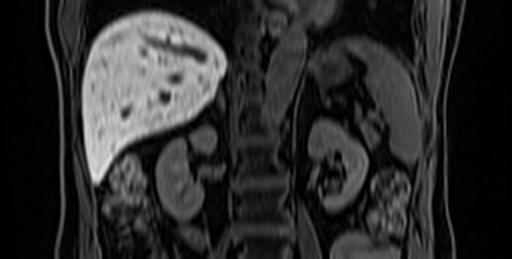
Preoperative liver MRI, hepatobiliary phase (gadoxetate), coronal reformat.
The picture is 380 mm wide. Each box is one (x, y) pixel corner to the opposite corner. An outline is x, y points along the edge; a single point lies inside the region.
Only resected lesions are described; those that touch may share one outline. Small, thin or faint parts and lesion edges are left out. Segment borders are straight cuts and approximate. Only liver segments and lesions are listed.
Segment 6 is seen at (82, 81) to (217, 181). Segment 7 is seen at (84, 8) to (225, 80).
This slice passes through no resected lesion.